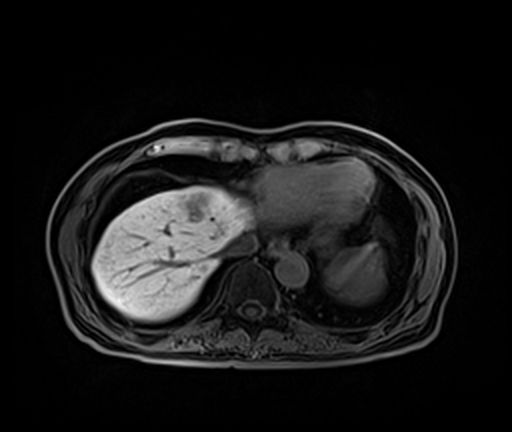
Hepatobiliary-phase MRI of the liver with Gd-EOB-DTPA, transverse slice.
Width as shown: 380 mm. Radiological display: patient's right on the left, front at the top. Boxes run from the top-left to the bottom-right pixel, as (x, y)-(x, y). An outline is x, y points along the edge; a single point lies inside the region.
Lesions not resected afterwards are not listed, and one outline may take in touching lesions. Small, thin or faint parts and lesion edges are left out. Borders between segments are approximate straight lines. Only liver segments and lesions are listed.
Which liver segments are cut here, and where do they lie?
Segment II: outline (230, 198) (233, 198) (237, 202) (237, 205) (240, 208) (245, 208) (247, 210) (247, 215) (249, 216) (249, 221) (247, 222) (247, 225) (245, 227) (242, 227) (235, 235) (234, 235) (234, 226) (232, 225) (232, 210) (230, 209). Segment IV lies at outline (190, 186) (219, 188) (229, 196) (233, 237) (224, 237) (205, 221) (184, 211) (162, 195) (162, 192) (183, 190). Segment VII lies at outline (208, 252) (215, 252) (213, 255) (217, 265) (203, 280) (193, 301) (185, 309) (163, 319) (138, 319) (120, 311) (102, 295) (92, 271) (92, 262) (96, 254). Segment VIII: outline (156, 194) (161, 194) (172, 204) (199, 218) (227, 238) (225, 245) (217, 251) (207, 253) (96, 253) (106, 228) (116, 216). The liver lesion occupies outline (194, 192) (213, 194) (213, 199) (203, 206) (205, 217) (199, 223) (188, 221) (186, 214) (180, 211) (176, 203) (178, 198), in segment IV, 28 mm across on this slice, darker than the surrounding parenchyma.